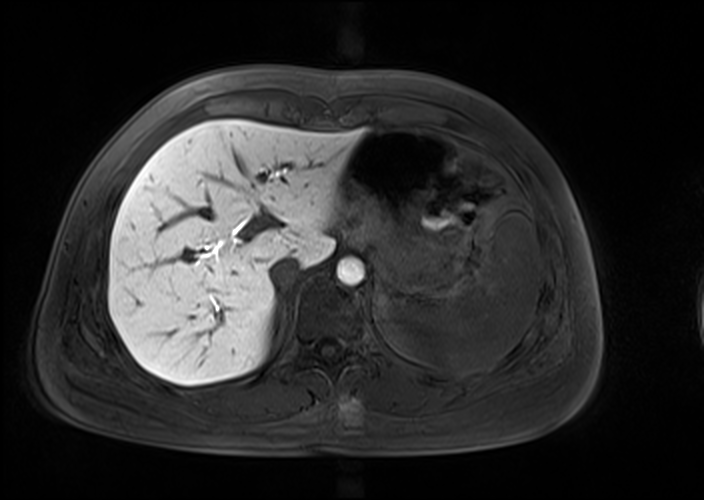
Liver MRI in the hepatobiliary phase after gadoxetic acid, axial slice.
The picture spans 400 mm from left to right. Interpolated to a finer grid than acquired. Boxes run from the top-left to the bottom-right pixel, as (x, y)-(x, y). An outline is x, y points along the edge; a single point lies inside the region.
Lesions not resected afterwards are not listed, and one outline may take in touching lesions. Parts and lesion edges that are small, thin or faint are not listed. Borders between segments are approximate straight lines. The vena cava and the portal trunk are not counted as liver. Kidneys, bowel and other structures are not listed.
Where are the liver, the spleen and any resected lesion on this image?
The liver occupies (108, 118)-(361, 383). The spleen occupies outline (506, 218) (525, 218) (533, 238) (537, 280) (533, 305) (501, 353) (479, 367) (456, 369) (446, 363) (446, 356) (431, 339) (412, 331) (412, 314) (416, 308) (459, 304) (482, 287) (494, 269) (496, 234).
This slice passes through no resected lesion.